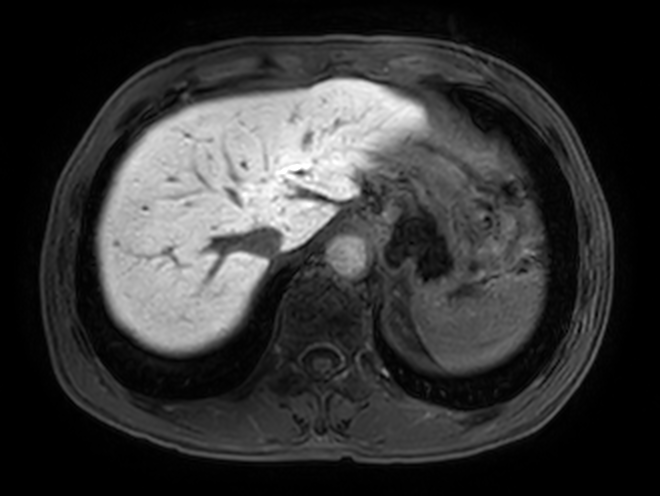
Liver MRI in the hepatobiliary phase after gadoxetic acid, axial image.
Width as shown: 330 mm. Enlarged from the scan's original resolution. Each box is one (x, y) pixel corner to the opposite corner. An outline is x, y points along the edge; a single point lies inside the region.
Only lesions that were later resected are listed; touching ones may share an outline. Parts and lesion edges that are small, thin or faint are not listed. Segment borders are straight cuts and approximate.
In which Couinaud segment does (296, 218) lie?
Couinaud segment I.
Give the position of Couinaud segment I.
Outline 282,196 319,198 331,202 335,211 301,245 284,249 280,234 273,227 262,223 262,216 268,206 276,198.
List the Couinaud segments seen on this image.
Couinaud segments I, II, IV, VII and VIII.
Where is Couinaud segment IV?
Outline 234,96 247,98 267,206 263,215 146,135 158,122 190,106.